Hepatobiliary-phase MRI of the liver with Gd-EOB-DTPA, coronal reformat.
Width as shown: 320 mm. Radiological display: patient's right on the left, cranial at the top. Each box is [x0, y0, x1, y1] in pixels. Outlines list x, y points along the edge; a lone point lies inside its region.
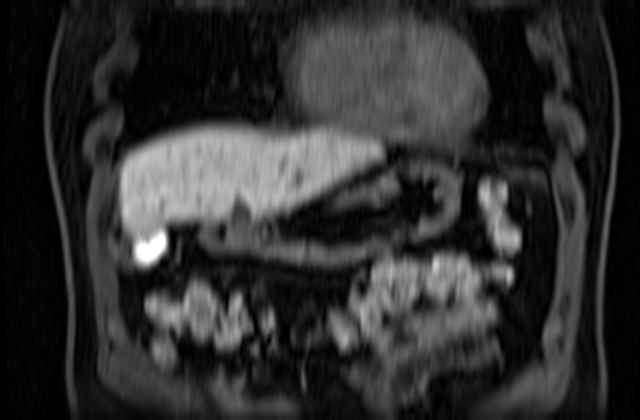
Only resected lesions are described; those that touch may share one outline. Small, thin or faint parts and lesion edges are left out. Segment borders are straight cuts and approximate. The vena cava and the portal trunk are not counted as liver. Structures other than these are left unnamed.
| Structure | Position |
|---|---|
| liver | outline 195,126 248,126 251,133 340,126 343,133 374,133 381,152 378,160 290,209 253,216 246,202 235,202 222,223 149,223 146,230 127,230 120,176 128,155 169,133 192,133 |
No resected lesion lies on this slice.